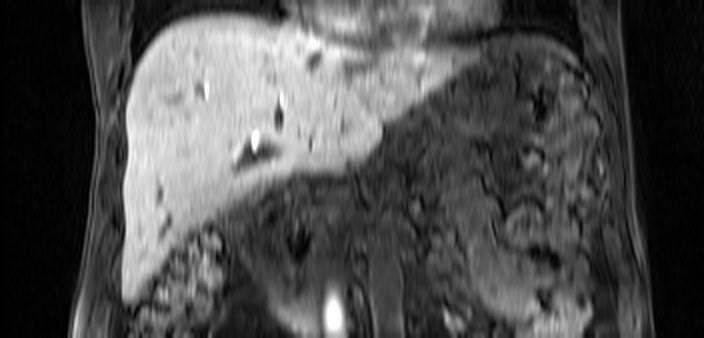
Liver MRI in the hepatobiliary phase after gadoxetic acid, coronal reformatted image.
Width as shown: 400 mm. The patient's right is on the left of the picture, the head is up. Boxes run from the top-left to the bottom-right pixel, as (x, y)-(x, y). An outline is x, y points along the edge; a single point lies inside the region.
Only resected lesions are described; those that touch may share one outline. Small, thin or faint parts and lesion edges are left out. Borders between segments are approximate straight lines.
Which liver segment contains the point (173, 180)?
Segment V.
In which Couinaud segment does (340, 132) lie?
Segment I.
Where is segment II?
Outline (329, 42) (344, 42) (375, 58) (398, 48) (483, 56) (469, 57) (440, 89) (381, 126) (352, 94) (336, 94) (332, 80) (342, 75).
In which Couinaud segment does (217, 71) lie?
Segment VIII.
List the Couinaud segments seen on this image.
Segments I, II, IV, V and VIII.